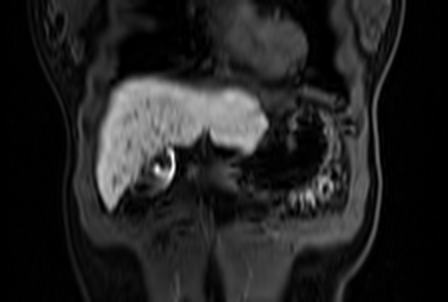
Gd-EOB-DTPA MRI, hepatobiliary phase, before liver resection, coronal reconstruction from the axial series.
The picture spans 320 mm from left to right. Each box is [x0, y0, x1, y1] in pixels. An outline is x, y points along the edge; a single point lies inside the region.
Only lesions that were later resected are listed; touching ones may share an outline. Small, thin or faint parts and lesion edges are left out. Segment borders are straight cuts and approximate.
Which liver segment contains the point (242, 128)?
Couinaud segment III.
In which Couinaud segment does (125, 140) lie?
Couinaud segment V.
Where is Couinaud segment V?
Outline 108,117 145,117 151,139 151,149 145,152 135,174 119,194 115,204 109,208 98,183 102,127.
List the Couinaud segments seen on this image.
Couinaud segments II, III, IV, V and VIII.
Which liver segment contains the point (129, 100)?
Couinaud segment VIII.